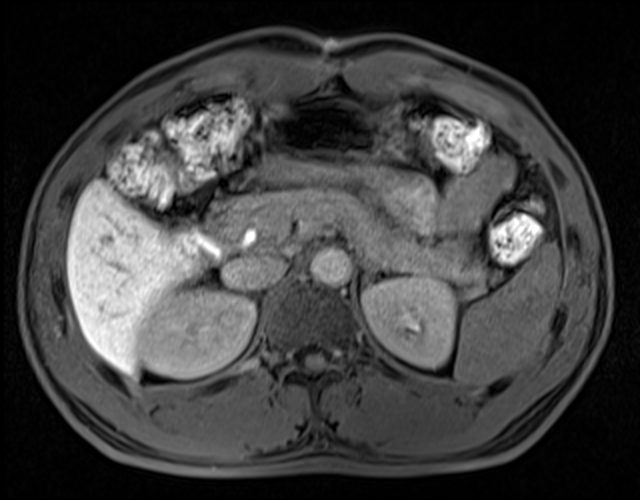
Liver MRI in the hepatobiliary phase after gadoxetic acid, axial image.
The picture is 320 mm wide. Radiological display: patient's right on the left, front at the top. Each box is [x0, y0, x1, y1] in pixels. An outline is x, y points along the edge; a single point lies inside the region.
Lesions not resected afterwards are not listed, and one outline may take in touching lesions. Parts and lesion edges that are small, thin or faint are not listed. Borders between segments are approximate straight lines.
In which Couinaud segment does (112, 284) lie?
Segment 6.
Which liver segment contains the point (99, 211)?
Segment 5.
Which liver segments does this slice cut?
Segments 5 and 6.